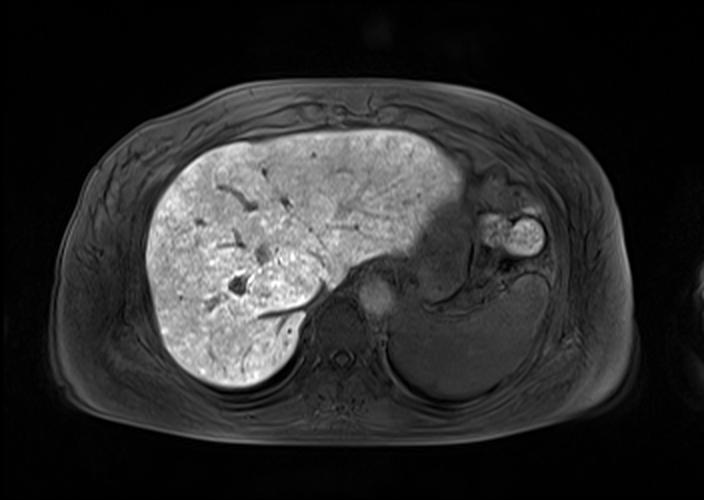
Gadoxetic acid (Gd-EOB-DTPA) enhanced liver MRI, hepatobiliary phase, transverse slice.
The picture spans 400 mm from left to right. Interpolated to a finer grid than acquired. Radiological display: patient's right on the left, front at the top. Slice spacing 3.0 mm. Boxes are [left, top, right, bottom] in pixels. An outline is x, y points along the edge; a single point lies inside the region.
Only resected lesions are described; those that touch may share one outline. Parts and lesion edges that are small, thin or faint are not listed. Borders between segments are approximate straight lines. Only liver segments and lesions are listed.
Segment I is seen at outline 326,260 339,260 349,266 345,279 333,289 328,289 320,279 320,272. Segment II is seen at outline 346,128 409,130 433,142 461,172 459,193 427,220 411,249 390,251 351,267 339,259 326,259 312,197 314,176 306,139 308,132. Segment IV lies at outline 292,132 307,132 309,169 313,176 311,197 325,250 325,263 319,277 158,201 170,182 204,152 234,142 267,142 274,136. Segment VII lies at outline 292,308 303,310 303,319 297,328 297,343 291,357 273,375 247,387 220,387 192,375 174,359 166,343 168,338. Segment VIII is seen at outline 156,200 306,274 317,276 323,285 315,297 301,307 162,339 156,327 150,282 146,277 146,236.